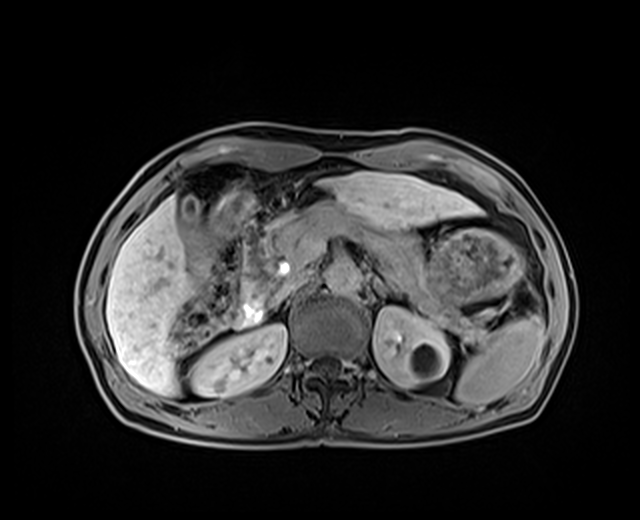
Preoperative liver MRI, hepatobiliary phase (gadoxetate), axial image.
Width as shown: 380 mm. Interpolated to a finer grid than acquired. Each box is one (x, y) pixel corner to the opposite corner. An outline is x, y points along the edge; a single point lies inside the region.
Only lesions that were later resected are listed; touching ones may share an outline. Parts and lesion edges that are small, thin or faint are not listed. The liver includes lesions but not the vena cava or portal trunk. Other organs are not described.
The liver is seen at (106, 194) to (193, 395) and (312, 170) to (485, 231). Spleen: (458, 320) to (537, 401). The right paraspinal musculature occupies (194, 390) to (323, 435). The left paraspinal musculature lies at (328, 392) to (461, 435).
This slice passes through no resected lesion.